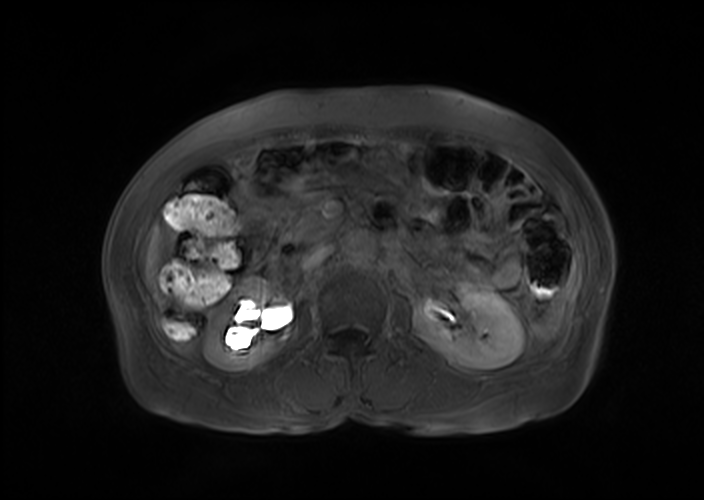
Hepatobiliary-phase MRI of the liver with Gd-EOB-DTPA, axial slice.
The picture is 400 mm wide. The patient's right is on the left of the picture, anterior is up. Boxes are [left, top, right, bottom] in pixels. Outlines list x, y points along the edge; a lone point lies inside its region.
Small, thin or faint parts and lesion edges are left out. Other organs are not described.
Right paraspinal muscle group (erector spinae): (318, 385). The left paraspinal muscle group (erector spinae) is seen at (414, 385).